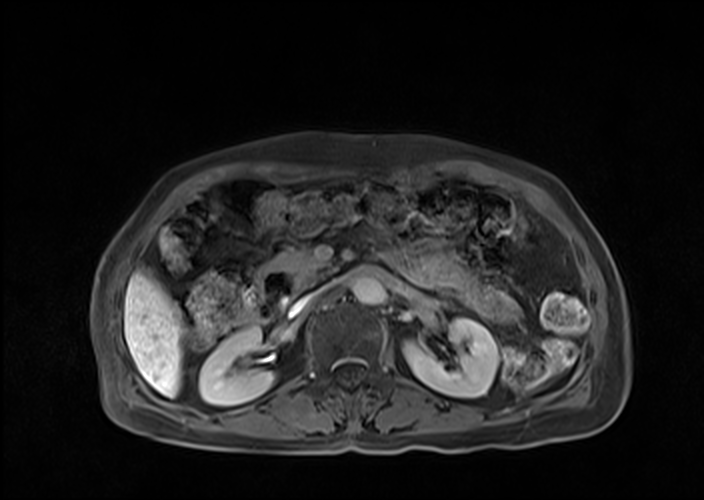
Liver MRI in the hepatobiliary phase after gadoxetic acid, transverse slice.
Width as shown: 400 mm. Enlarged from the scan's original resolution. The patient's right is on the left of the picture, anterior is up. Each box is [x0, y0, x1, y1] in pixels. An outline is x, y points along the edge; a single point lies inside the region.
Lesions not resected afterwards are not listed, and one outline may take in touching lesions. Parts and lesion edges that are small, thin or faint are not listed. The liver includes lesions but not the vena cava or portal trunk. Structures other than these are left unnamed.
Liver: outline 134,270 143,270 171,298 179,314 179,389 175,397 166,397 142,377 126,341 124,296. The right back muscle group (paraspinal) is seen at outline 298,396 309,396 318,408 326,400 341,398 345,404 345,417 341,423 333,424 335,429 331,433 306,431 295,437 250,435 224,425 230,418 269,410 280,400. The left back muscle group (paraspinal) is seen at outline 404,392 421,396 440,414 475,410 481,419 453,431 420,431 411,425 396,425 384,433 375,419 364,415 366,396 381,400 387,410 392,407 392,398.